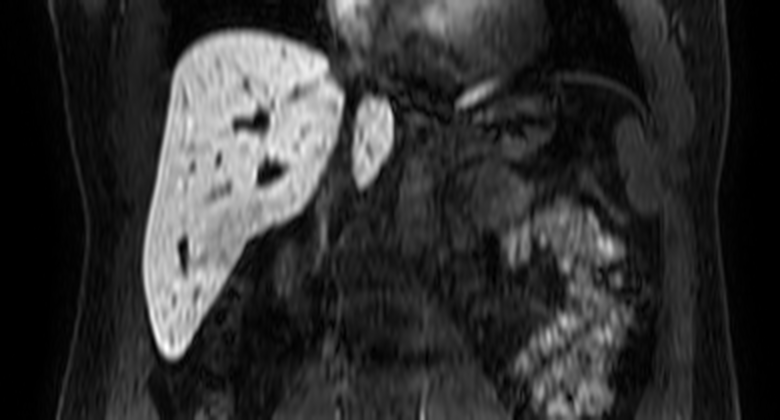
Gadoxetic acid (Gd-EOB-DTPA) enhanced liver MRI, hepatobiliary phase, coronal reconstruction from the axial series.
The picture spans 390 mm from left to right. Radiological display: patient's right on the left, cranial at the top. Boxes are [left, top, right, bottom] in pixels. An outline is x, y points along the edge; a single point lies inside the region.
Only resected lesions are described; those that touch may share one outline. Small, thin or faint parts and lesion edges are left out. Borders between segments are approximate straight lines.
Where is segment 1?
Outline 341,120 345,122 339,124 339,130 335,137 337,142 333,145 335,154 331,157 331,162 323,169 323,178 321,179 320,157 322,149 326,146 336,125 339,124 and outline 363,96 387,97 395,138 385,149 391,154 381,161 379,166 383,170 366,187 357,187 348,174 356,157 344,149 352,146 354,121 358,118 354,113 360,110 356,105.
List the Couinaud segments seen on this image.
Segments 1, 2, 5 and 8.
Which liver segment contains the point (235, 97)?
Segment 8.
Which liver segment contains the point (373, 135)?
Segment 1.
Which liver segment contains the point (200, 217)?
Segment 5.